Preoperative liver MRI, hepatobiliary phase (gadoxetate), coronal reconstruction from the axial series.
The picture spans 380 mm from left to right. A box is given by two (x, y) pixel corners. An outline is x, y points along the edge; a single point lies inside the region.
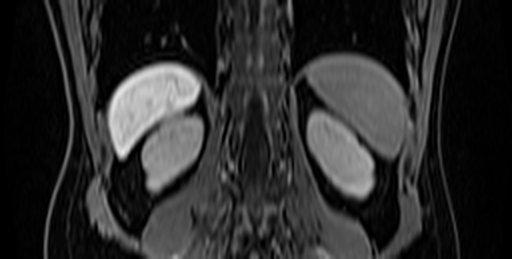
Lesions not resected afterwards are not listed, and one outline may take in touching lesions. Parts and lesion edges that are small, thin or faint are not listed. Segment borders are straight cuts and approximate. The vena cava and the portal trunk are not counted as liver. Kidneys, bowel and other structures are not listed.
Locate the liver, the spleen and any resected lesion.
The liver is seen at (108, 65)-(199, 157). The spleen lies at (304, 53)-(405, 161).
This slice passes through no resected lesion.